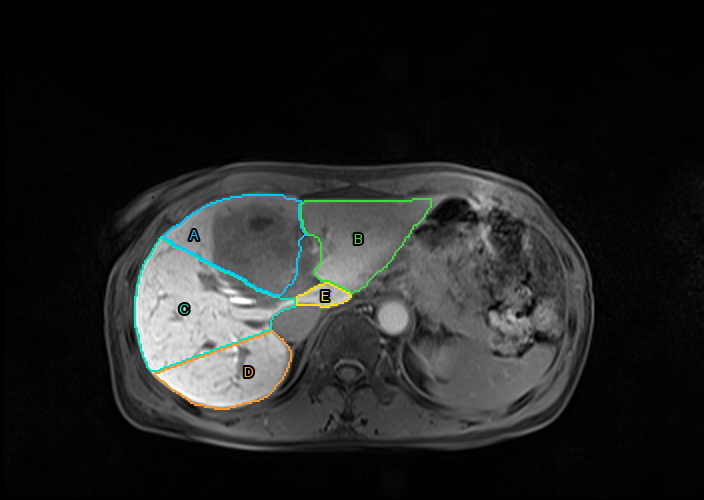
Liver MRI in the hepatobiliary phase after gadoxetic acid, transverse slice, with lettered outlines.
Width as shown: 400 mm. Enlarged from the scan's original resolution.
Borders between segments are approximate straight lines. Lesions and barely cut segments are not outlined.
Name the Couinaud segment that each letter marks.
A: Couinaud segment IV
B: Couinaud segment III
C: Couinaud segment VIII
D: Couinaud segment VII
E: Couinaud segment I